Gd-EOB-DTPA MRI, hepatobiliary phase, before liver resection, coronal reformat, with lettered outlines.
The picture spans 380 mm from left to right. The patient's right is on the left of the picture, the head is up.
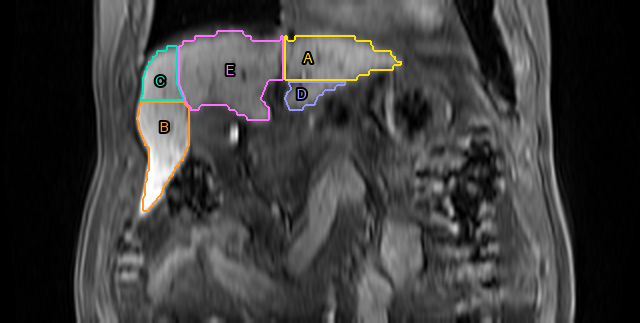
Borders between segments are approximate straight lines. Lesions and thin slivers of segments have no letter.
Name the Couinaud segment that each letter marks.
A: segment II (left lateral section, superior)
B: segment V (right anterior section, inferior)
C: segment VIII (right anterior section, superior)
D: segment III (left lateral section, inferior)
E: segment IV (left medial section)